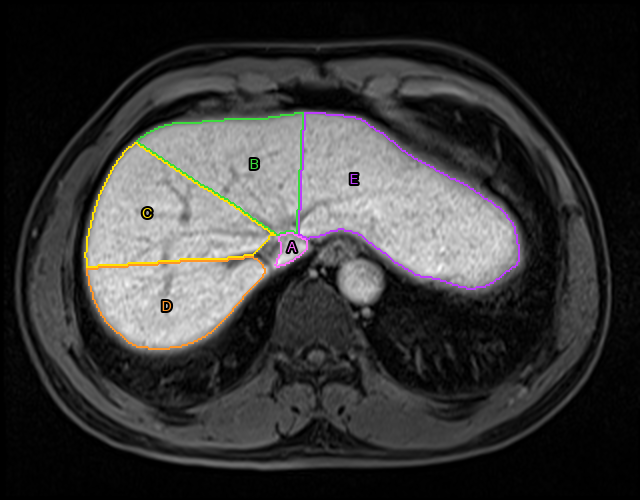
Preoperative liver MRI, hepatobiliary phase (gadoxetate), transverse slice, with lettered outlines.
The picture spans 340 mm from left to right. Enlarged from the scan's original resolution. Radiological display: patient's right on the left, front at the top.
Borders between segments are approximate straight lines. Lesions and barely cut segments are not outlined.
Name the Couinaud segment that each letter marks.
A: Couinaud segment I
B: Couinaud segment IV
C: Couinaud segment VIII
D: Couinaud segment VII
E: Couinaud segment II